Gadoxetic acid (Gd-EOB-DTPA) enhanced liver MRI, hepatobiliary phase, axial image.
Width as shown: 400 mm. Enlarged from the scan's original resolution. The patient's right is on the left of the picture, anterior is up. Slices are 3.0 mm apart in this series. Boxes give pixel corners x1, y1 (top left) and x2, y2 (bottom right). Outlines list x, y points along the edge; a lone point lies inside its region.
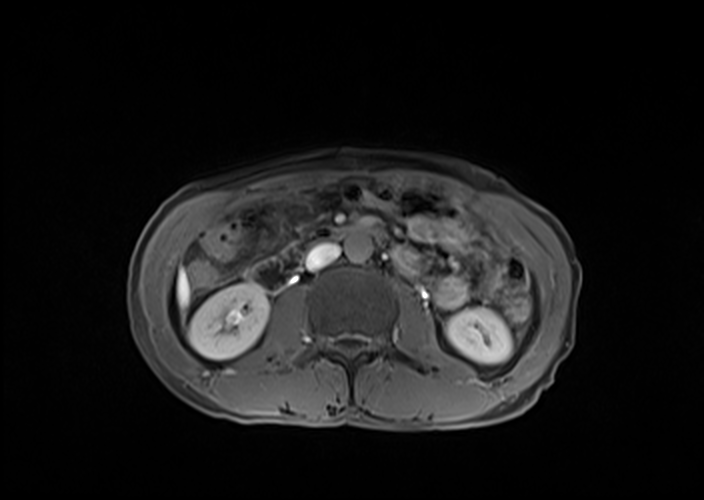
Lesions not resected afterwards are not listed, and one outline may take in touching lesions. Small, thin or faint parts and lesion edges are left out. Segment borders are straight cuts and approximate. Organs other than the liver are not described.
{"segment 6": "outline 178,278 187,278 189,282 189,303 187,307 180,307 178,303"}
This slice passes through no resected lesion.